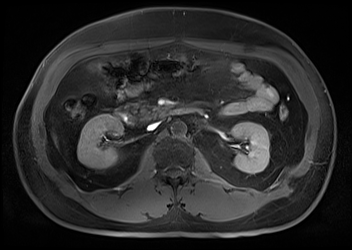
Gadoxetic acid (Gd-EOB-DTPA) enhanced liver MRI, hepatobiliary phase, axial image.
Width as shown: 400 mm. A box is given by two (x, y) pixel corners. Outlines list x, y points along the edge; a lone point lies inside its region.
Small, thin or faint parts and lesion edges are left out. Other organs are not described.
{"right paraspinal muscle group (erector spinae)": "(93, 183)-(172, 222)", "left paraspinal muscle group (erector spinae)": "(180, 182)-(256, 221)"}